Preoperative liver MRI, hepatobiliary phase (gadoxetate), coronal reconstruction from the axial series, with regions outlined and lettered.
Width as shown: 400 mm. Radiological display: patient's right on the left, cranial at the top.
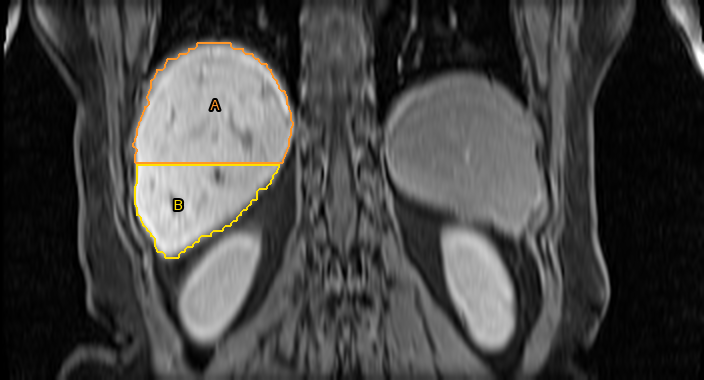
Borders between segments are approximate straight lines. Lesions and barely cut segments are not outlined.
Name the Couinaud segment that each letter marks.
A: segment VII
B: segment VI